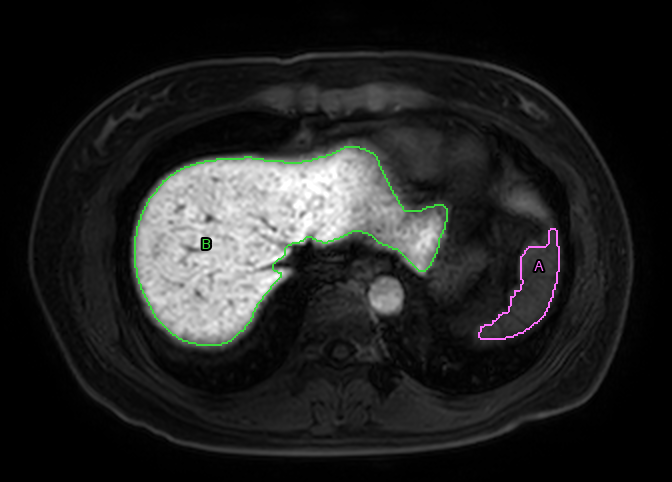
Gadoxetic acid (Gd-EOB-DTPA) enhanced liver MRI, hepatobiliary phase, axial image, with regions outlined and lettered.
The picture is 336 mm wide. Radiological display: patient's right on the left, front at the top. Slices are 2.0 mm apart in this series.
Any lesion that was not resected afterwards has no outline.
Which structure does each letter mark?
A: spleen
B: liver